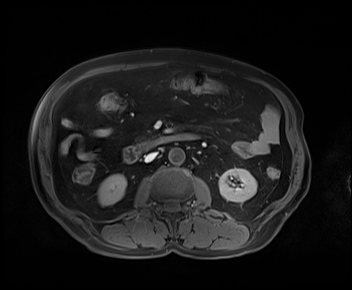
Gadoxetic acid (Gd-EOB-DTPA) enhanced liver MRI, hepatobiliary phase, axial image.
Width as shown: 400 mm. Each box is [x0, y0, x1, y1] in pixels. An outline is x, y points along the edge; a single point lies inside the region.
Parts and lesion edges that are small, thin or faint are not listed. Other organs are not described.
Findings:
- Right paraspinal musculature: outline 142,214 148,214 151,217 146,219 151,222 161,222 166,226 169,233 161,247 144,247 140,244 137,248 128,248 111,243 104,238 103,231 107,227 124,226 133,216
- Left paraspinal musculature: outline 207,216 216,221 242,224 246,226 249,235 243,243 244,245 234,249 212,249 210,247 200,248 195,246 186,246 184,244 185,240 180,233 182,222 192,220 197,217 207,220